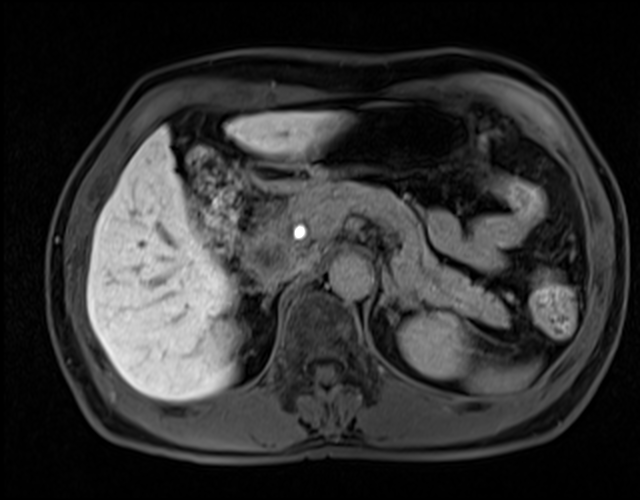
Gd-EOB-DTPA MRI, hepatobiliary phase, before liver resection, transverse slice.
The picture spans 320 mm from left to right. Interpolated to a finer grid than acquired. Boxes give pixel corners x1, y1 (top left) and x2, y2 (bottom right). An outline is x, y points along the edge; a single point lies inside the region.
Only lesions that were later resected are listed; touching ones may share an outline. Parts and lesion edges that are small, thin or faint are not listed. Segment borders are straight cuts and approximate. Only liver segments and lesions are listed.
Segment III is seen at outline 274,108 343,110 359,121 339,137 301,155 254,153 222,129 228,118 250,110. Segment V: outline 162,126 171,134 175,169 181,178 189,215 227,279 88,279 98,214 136,150. Segment VI occupies outline 88,280 229,280 233,284 229,303 213,318 209,339 217,350 219,363 235,368 235,379 223,391 187,403 164,403 138,391 112,365 90,325.
This slice passes through no resected lesion.